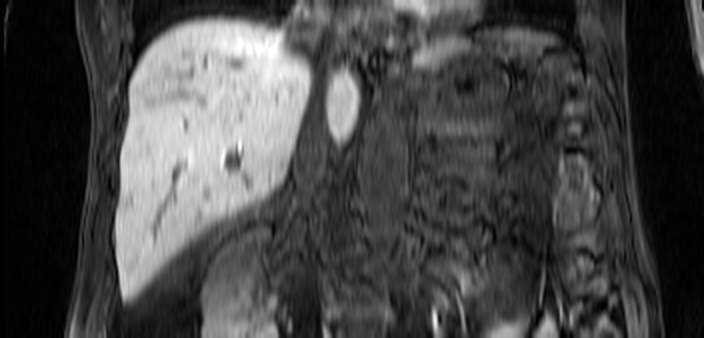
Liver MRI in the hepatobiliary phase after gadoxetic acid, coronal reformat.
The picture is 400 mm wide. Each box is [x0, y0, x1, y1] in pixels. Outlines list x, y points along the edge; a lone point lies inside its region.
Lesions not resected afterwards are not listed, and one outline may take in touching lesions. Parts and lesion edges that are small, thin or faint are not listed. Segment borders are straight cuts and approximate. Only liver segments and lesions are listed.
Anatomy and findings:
- Segment I: outline 335,69 348,69 351,74 356,74 357,88 361,91 357,120 348,142 335,142 328,130 326,91
- Segment II: (430, 57)
- Segment V: outline 125,132 297,132 297,146 293,157 287,159 283,178 275,188 264,200 253,200 244,210 237,210 234,216 220,216 218,221 207,221 195,231 116,231 120,154
- Segment VI: outline 116,232 195,232 195,236 171,254 157,273 135,291 132,300 123,300
- Segment VIII: outline 193,16 244,16 247,21 262,21 264,26 283,27 289,46 311,64 300,131 126,131 128,85 138,59 169,26 190,21
This slice passes through no resected lesion.